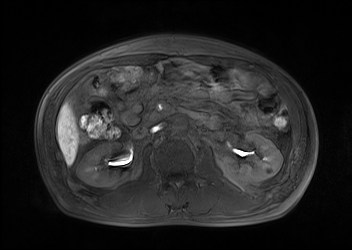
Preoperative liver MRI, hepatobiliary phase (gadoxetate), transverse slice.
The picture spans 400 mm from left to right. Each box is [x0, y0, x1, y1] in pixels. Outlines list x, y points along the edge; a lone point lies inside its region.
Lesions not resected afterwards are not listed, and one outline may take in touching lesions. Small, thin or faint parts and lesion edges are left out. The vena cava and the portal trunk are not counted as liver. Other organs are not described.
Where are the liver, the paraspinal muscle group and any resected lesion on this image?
The liver occupies outline 64,106 67,106 71,113 77,135 75,154 70,164 68,164 66,161 58,136 58,122 61,109. The right paraspinal muscle group is seen at (148, 205). The left paraspinal muscle group is seen at (210, 200).
No resected lesion lies on this slice.